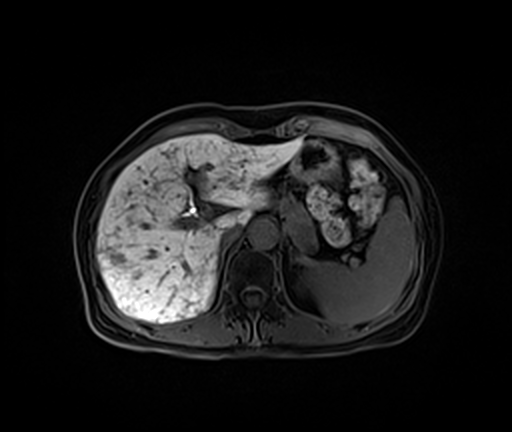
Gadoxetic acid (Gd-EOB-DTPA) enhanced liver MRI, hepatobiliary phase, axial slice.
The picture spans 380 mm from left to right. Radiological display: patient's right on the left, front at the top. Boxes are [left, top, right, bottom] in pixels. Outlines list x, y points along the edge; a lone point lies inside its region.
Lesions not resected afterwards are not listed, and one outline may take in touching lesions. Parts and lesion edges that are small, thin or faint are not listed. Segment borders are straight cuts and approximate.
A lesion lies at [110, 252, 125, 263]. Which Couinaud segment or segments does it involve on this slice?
Segment 5.
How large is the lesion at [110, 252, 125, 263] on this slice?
About 12 mm.
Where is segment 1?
Outline 240,208 251,210 251,217 247,220 247,223 243,225 238,223 220,233 216,229 216,220 220,216.
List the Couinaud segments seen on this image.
Segments 1, 3, 4, 5 and 6.
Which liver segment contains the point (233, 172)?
Segment 3.
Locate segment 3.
Outline 196,134 215,134 244,146 269,146 292,140 299,140 301,145 285,163 257,180 263,203 248,209 214,201 206,195 208,168 203,165 194,167 190,163 184,139 184,136.
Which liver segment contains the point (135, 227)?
Segment 5.
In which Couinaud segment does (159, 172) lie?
Segment 4.